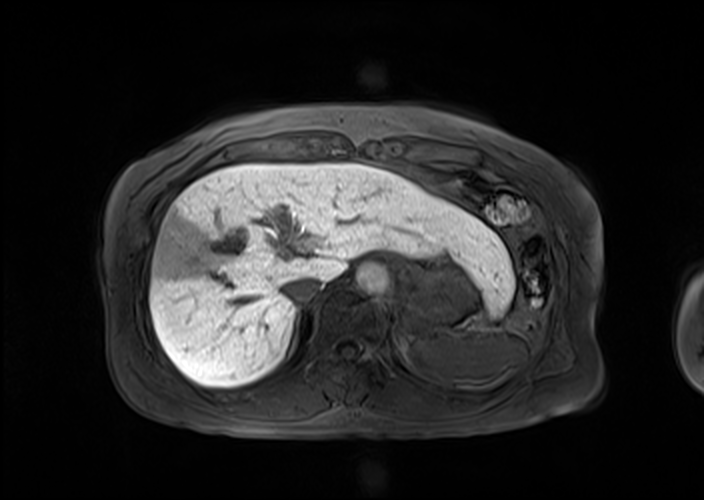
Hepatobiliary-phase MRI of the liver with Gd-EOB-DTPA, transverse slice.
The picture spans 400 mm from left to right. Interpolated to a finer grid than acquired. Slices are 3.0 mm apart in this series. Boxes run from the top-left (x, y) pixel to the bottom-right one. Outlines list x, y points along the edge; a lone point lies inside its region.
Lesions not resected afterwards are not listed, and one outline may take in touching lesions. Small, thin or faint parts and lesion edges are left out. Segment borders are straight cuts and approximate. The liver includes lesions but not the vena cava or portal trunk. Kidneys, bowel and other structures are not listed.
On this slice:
- Liver: outline 246,164 357,164 459,208 507,252 513,291 505,313 499,319 488,313 482,288 447,249 429,255 368,249 346,259 329,281 298,277 279,288 295,313 285,353 269,371 239,385 188,377 162,347 152,319 156,242 172,202 188,186
- Spleen: outline 474,338 515,338 521,342 521,357 515,363 508,363 505,369 492,373 491,377 474,379 440,377 426,369 414,353 414,346 420,340
- Hepatic lesion: outline 240,224 243,224 249,230 249,239 243,253 239,255 214,255 210,253 208,249 210,242 223,238 226,230 235,228; in segment VIII, extending into segment IV; measuring 26 mm on this slice; darker than the surrounding parenchyma